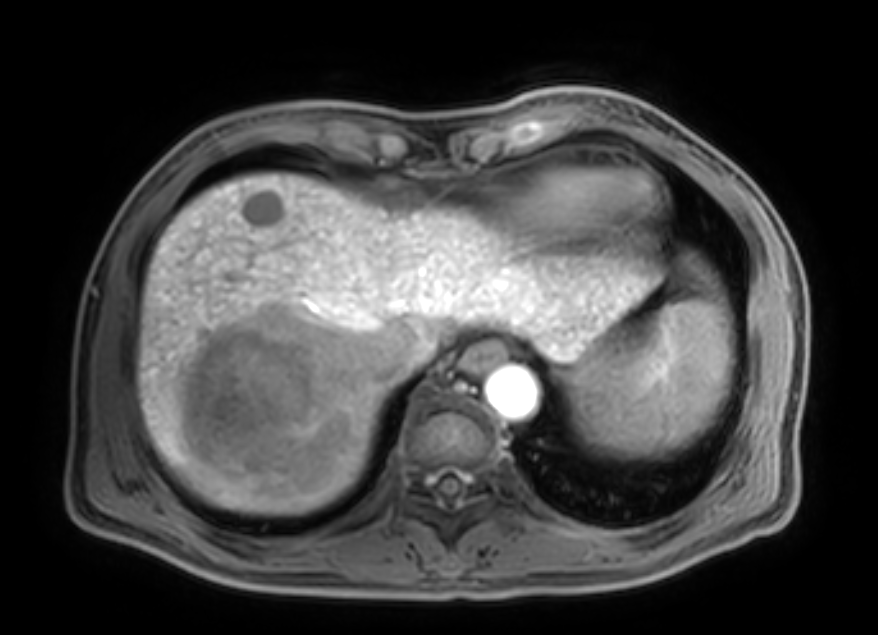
Gadoxetic acid (Gd-EOB-DTPA) enhanced liver MRI, hepatobiliary phase: 7 axial slices through the liver, ordered from head to feet.
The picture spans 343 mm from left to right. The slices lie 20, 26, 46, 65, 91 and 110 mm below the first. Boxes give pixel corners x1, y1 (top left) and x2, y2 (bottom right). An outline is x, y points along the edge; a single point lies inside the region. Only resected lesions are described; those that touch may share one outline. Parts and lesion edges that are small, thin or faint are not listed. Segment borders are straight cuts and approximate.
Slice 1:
Cuts S2, S4, S7 and S8. Lesion 1 at x1=176 y1=298 x2=412 y2=508, in S7, extending into S8, measuring 101 mm on this slice, hypointense to the surrounding liver. Lesion 2 at x1=244 y1=191 x2=286 y2=225, located in S4, partly also S8, 18 mm across on this slice, hypointense to the surrounding liver.
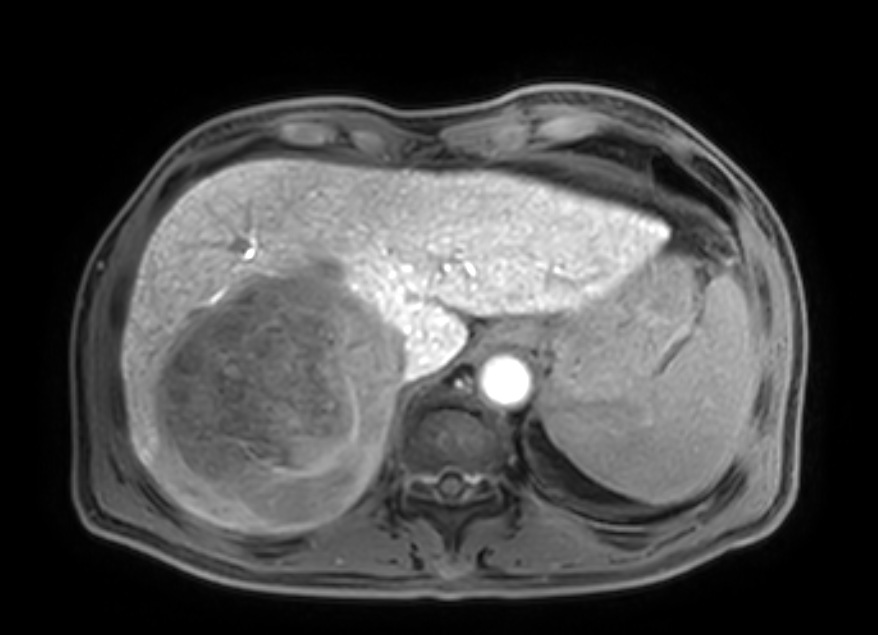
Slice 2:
Cuts S1, S2, S4, S7 and S8. Lesion 1 at x1=156 y1=261 x2=404 y2=531, lying in S7, extending into S8, 108 mm across on this slice.
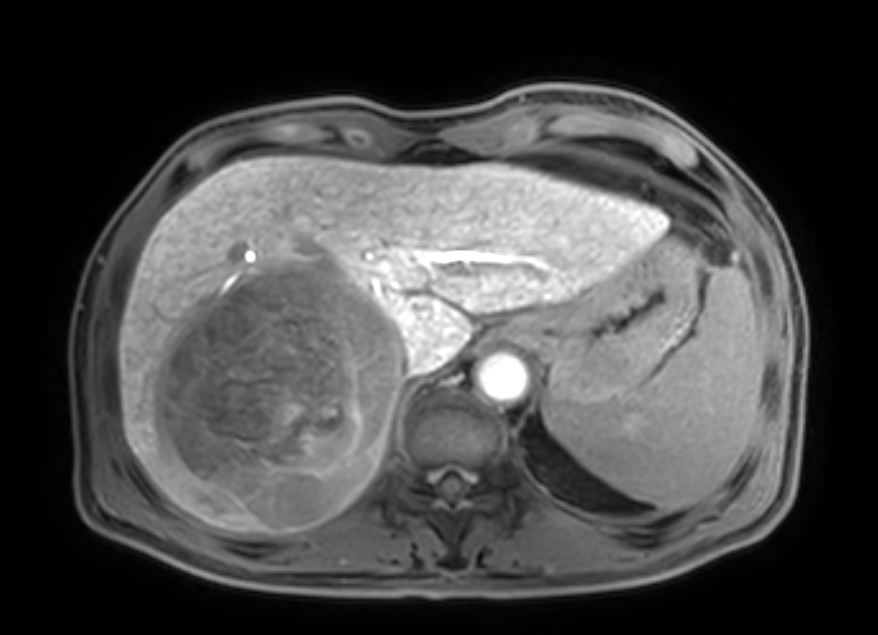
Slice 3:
Cuts S1, S2, S4, S7 and S8. Lesion 1 at x1=159 y1=256 x2=407 y2=530, lying in S7, extending into S8, measuring 110 mm on this slice.
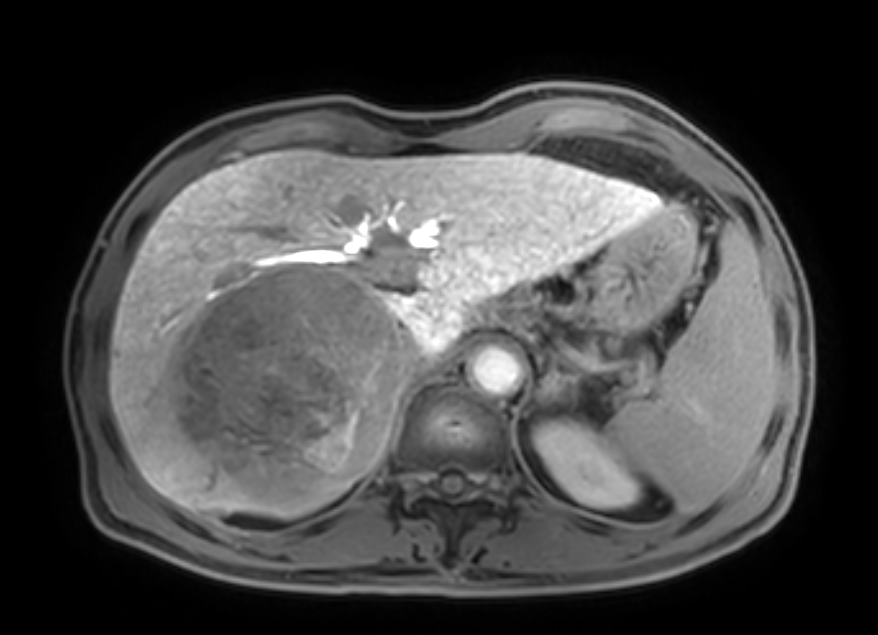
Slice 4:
Cuts S1, S3, S4, S5 and S6. Lesion 1 at x1=174 y1=266 x2=414 y2=514, lying in S6 with extension into S5, 98 mm across on this slice. Lesion 3 at x1=338 y1=197 x2=363 y2=224, located in S4, 11 mm across on this slice, hypointense relative to the liver.
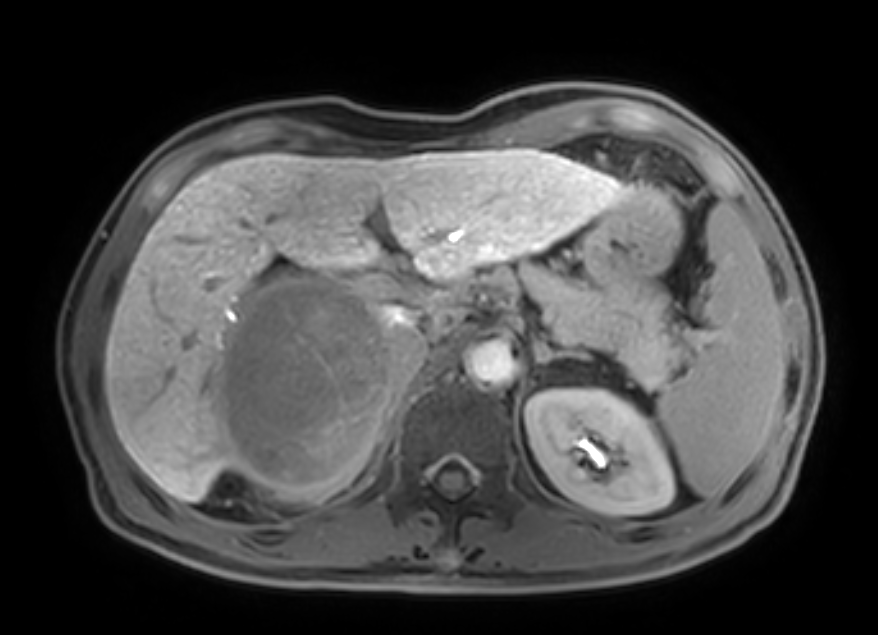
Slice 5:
Cuts S3, S4, S5 and S6. Lesion 1 at x1=218 y1=283 x2=394 y2=491, in S6, extending into S5, 82 mm across on this slice.
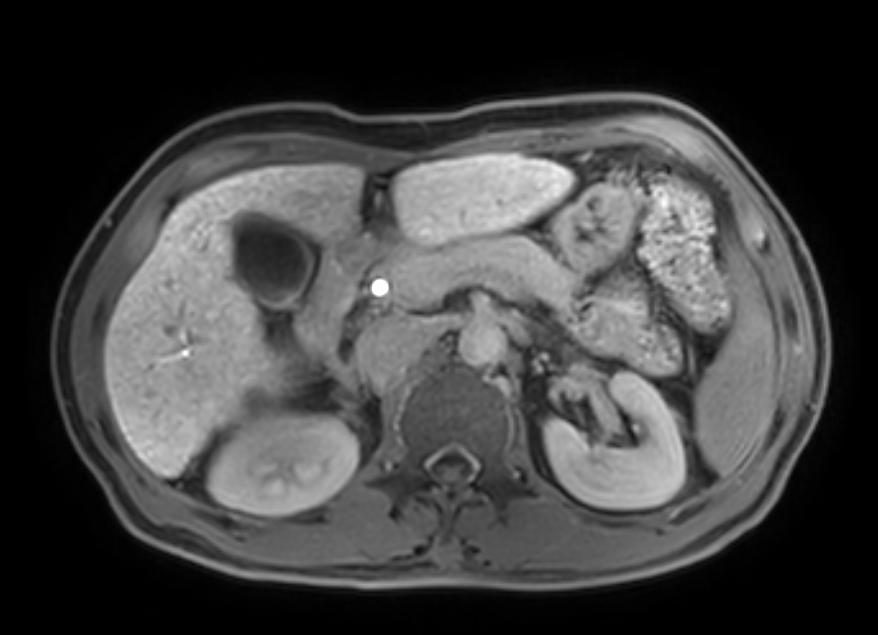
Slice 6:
Cuts S3, S4, S5 and S6.
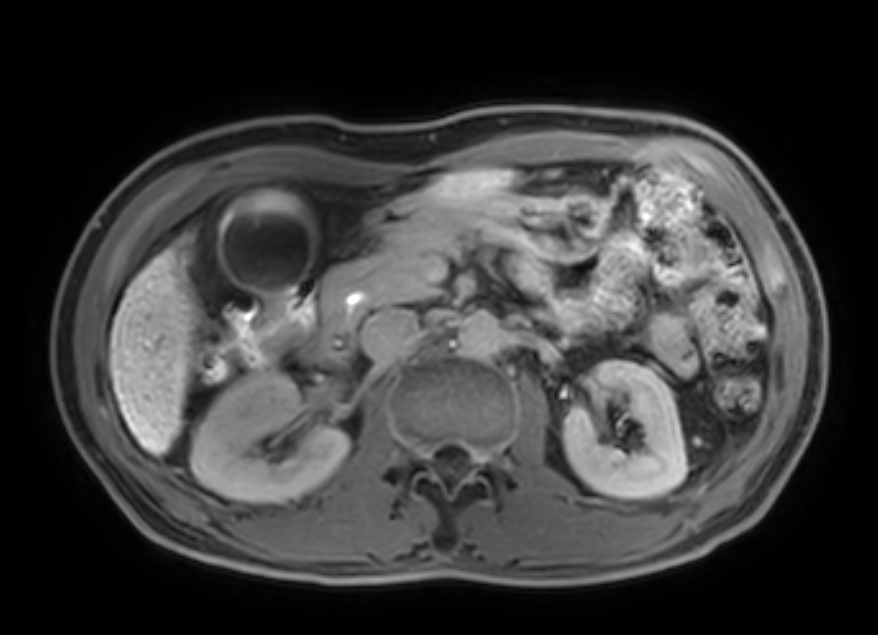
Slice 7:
Cuts the liver.
Overall: lesion 1 in S5, S6, S7 and S8, up to 110 mm across; lesion 2 in S4 with extension into S8, up to 18 mm across; lesion 3 in S4, up to 11 mm across; later resected.